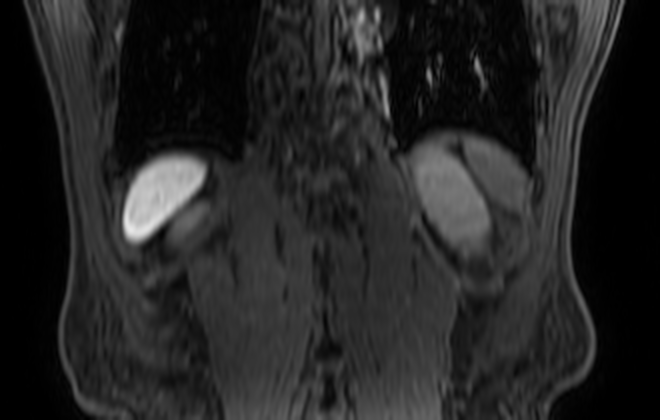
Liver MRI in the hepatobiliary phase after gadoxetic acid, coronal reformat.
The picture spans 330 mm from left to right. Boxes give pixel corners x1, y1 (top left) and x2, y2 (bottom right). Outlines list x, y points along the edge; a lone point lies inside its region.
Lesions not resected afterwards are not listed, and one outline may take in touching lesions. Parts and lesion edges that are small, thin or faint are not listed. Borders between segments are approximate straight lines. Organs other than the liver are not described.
Couinaud segment VI occupies outline 137,180 199,180 199,182 195,190 148,235 143,235 140,239 131,239 126,234 124,226 124,209 132,185. Couinaud segment VII is seen at outline 167,156 186,156 189,160 194,160 197,164 200,164 203,169 203,174 201,178 200,179 138,179 140,173 149,164 154,164 157,160 164,160.